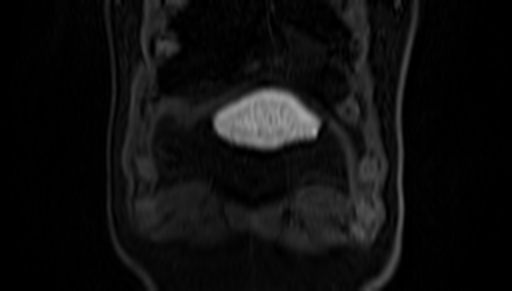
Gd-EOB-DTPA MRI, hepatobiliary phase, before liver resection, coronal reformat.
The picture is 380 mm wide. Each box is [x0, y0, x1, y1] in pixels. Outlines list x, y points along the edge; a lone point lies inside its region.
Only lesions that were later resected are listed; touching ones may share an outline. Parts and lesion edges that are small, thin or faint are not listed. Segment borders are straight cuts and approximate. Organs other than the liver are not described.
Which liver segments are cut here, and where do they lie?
Couinaud segment II occupies outline 263,89 274,89 277,93 288,93 289,96 252,96 253,93 260,93. Couinaud segment III occupies outline 243,97 294,97 301,107 315,118 317,128 313,136 285,140 274,149 257,149 254,144 238,144 236,140 228,140 218,132 214,118 217,113 229,105 234,105.
No lesion that was later resected is cut by this slice.